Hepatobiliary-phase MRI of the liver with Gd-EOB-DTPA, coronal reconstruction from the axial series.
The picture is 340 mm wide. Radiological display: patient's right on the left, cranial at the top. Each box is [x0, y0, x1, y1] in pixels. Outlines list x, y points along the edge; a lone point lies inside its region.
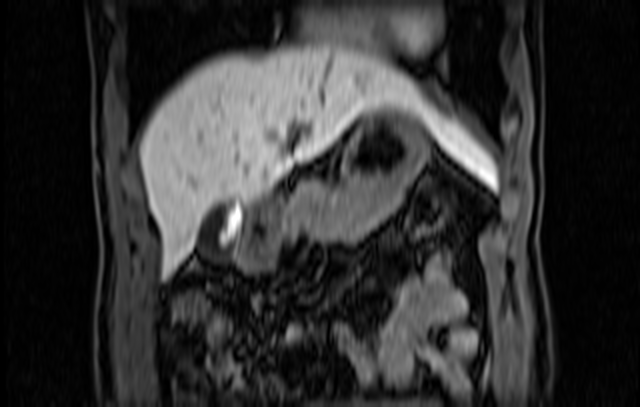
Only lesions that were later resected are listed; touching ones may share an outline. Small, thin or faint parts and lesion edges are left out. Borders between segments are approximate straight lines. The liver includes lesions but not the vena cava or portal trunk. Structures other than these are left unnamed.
The liver is seen at outline 291,45 354,45 383,57 413,80 439,119 475,142 497,190 449,152 418,112 359,112 314,157 296,156 304,134 298,119 285,137 285,173 249,202 213,202 193,247 165,276 140,151 152,114 212,57 270,57.